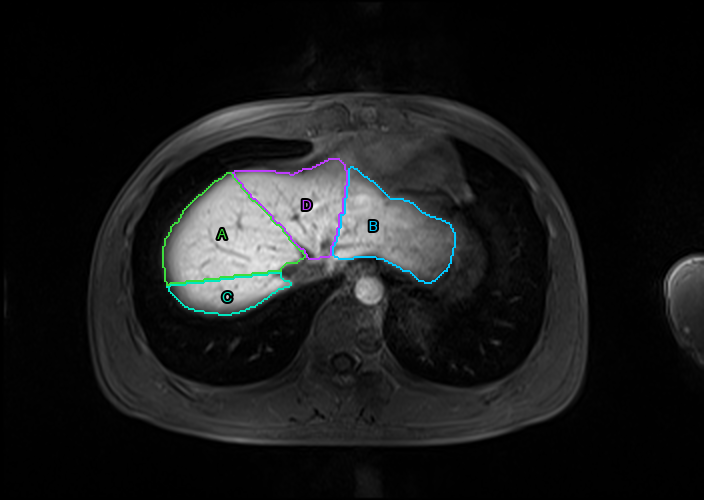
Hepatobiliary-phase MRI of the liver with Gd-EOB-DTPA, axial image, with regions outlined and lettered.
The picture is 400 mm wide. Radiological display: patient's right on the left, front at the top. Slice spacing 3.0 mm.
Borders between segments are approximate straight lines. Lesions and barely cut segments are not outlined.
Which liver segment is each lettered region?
A: segment VIII
B: segment II
C: segment VII
D: segment IV